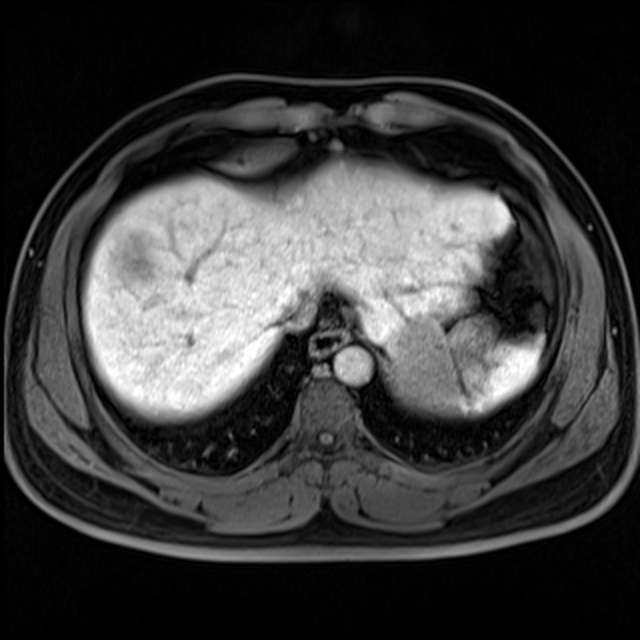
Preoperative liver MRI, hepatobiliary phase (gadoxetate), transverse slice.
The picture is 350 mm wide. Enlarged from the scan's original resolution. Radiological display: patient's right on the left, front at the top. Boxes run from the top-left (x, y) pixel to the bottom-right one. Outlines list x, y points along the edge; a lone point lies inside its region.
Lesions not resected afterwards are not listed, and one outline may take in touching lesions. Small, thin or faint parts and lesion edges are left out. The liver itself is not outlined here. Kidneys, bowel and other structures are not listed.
Located structures:
- Spleen: (392, 318) to (495, 409)